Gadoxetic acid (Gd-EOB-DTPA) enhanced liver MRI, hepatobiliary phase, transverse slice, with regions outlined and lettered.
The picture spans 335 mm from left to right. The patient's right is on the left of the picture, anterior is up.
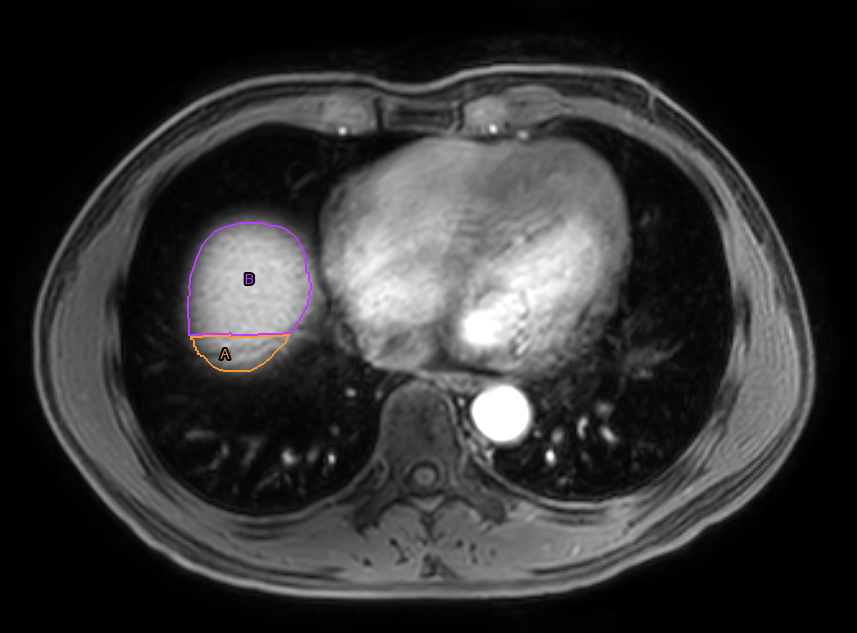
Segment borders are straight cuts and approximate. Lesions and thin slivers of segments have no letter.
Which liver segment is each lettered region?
A: segment VII (right posterior section, superior)
B: segment VIII (right anterior section, superior)